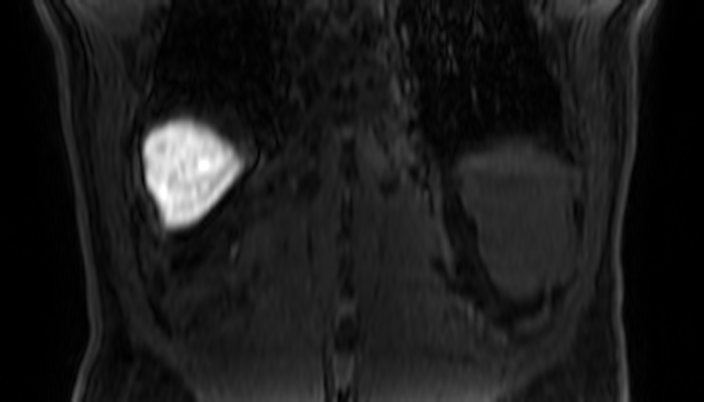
Hepatobiliary-phase MRI of the liver with Gd-EOB-DTPA, coronal reformatted image.
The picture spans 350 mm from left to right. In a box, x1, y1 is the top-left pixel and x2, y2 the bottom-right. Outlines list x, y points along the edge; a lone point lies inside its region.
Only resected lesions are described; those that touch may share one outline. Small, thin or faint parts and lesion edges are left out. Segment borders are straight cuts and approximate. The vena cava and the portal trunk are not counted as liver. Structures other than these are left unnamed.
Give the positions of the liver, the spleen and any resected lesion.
The liver occupies x1=144 y1=125 x2=237 y2=224. The spleen is seen at x1=462 y1=153 x2=569 y2=296.